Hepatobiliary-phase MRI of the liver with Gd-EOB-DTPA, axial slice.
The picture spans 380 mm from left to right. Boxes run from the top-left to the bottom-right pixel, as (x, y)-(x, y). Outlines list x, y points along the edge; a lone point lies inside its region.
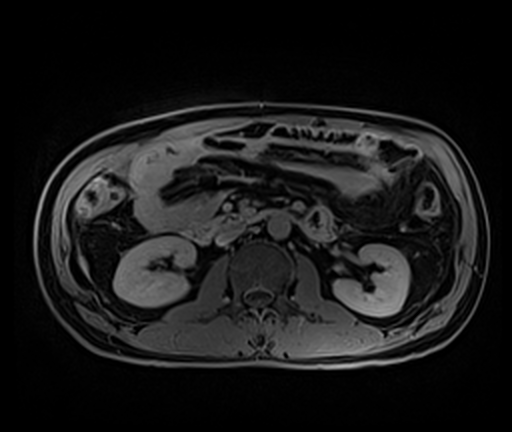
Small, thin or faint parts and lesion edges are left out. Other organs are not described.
Findings:
- Right paraspinal muscle group: outline (218, 316) (227, 316) (232, 322) (255, 322) (255, 335) (249, 344) (249, 355) (182, 353) (152, 347) (147, 343) (144, 345) (138, 337) (138, 332) (142, 328) (156, 324) (173, 322) (205, 326) (211, 324)
- Left paraspinal muscle group: outline (298, 316) (303, 316) (308, 324) (367, 324) (383, 334) (383, 341) (375, 347) (355, 353) (290, 357) (288, 352) (284, 351) (283, 357) (276, 357) (270, 353) (274, 344) (266, 337) (264, 324) (274, 318) (285, 324) (290, 318)